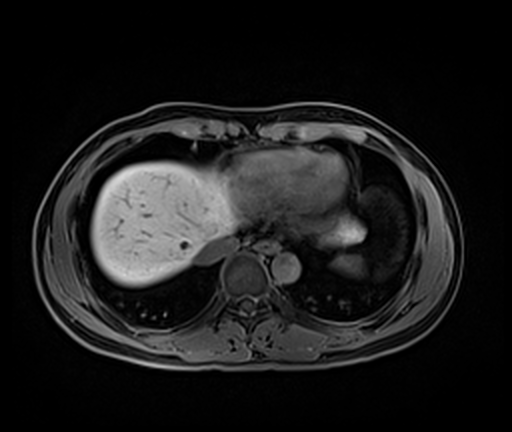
Hepatobiliary-phase MRI of the liver with Gd-EOB-DTPA, transverse slice.
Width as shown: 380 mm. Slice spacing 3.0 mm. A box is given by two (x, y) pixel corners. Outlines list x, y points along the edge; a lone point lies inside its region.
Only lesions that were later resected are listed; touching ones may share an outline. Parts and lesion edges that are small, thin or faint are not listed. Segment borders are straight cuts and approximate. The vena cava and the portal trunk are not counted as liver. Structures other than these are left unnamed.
Liver: outline (152, 162) (171, 162) (198, 172) (217, 174) (225, 182) (235, 216) (235, 225) (228, 229) (227, 233) (208, 239) (201, 249) (193, 254) (185, 267) (147, 283) (124, 283) (112, 277) (98, 261) (92, 243) (94, 212) (100, 192) (110, 178) (130, 166) and outline (342, 222) (353, 222) (354, 224) (357, 224) (361, 228) (363, 235) (357, 241) (338, 241) (337, 239) (332, 239) (334, 232) (338, 229) (338, 226). The spleen occupies outline (344, 254) (355, 254) (361, 263) (353, 269) (342, 269) (341, 267) (334, 265) (334, 260) (338, 256) (343, 256).
This slice passes through no resected lesion.